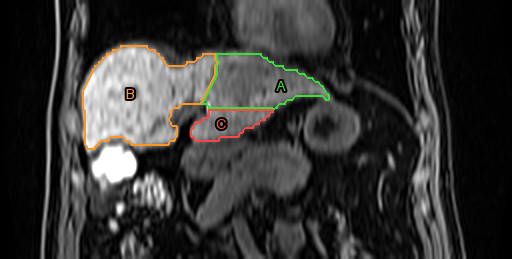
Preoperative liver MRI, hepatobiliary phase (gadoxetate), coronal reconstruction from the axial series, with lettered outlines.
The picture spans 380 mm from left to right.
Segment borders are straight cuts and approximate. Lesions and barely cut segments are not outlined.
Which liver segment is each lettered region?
A: segment II
B: segment IV
C: segment III